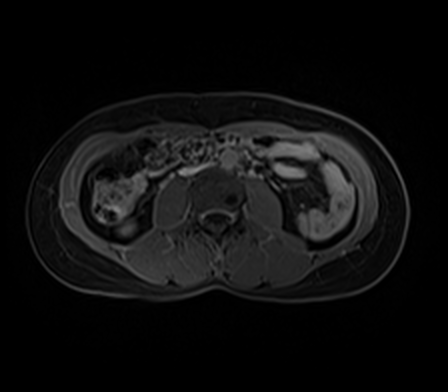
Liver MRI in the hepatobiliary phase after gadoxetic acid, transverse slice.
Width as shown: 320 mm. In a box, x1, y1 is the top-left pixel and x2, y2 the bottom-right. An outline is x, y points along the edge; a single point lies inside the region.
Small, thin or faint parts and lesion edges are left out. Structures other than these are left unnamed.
The right paraspinal muscle group (erector spinae) is seen at outline 166,234 171,234 173,251 176,254 184,253 186,242 205,246 209,271 201,281 191,285 178,285 173,279 167,283 150,281 136,273 124,261 126,250 139,248. Left paraspinal muscle group (erector spinae): outline 244,234 247,234 252,242 257,242 258,246 261,246 266,238 273,238 278,246 307,250 309,269 293,285 285,287 272,287 265,275 251,285 234,283 230,279 228,250.